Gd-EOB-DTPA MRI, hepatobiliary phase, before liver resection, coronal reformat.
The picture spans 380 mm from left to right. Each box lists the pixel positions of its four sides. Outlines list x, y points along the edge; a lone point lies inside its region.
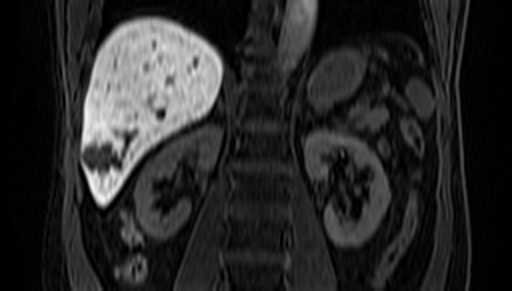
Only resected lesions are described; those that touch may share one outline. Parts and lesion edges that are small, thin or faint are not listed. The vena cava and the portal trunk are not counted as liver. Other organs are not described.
The liver is seen at outline (139, 16) (172, 20) (206, 40) (221, 61) (221, 79) (215, 99) (203, 116) (183, 124) (146, 149) (125, 174) (115, 196) (103, 203) (103, 209) (94, 200) (92, 183) (82, 164) (84, 106) (102, 45) (121, 24) (137, 20). Spleen: outline (412, 77) (421, 77) (429, 90) (433, 106) (429, 116) (420, 116) (408, 95) (408, 86). The focal liver lesion occupies outline (93, 137) (98, 137) (100, 141) (110, 141) (119, 154) (125, 154) (122, 169) (110, 169) (106, 177) (97, 177) (86, 168) (82, 150) (90, 144), 33 mm across on this slice, hypointense to the surrounding liver.